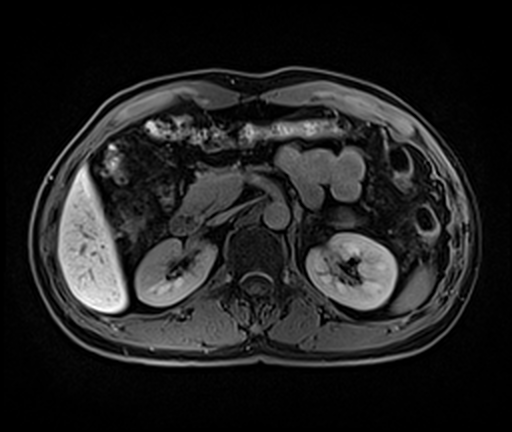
Liver MRI in the hepatobiliary phase after gadoxetic acid, axial image.
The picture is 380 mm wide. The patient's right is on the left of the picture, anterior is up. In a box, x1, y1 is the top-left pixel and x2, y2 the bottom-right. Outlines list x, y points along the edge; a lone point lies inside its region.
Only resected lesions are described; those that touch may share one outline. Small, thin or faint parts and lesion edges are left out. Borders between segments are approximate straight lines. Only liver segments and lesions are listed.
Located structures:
- S5: x1=58 y1=168 x2=115 y2=271
- S6: outline 116,258 125,288 125,305 121,309 100,311 86,305 72,293 64,272